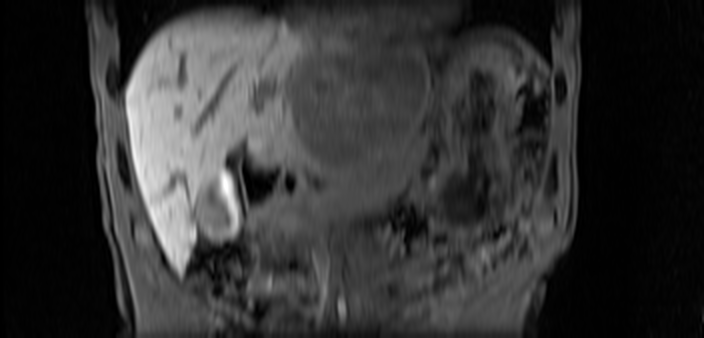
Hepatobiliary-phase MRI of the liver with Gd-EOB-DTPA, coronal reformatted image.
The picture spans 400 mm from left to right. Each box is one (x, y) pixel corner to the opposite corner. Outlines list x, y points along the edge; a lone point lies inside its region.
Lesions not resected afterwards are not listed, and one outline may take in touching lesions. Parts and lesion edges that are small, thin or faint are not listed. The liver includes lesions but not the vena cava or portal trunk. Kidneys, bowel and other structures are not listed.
{"liver": "outline 192,11 259,11 301,32 408,37 429,54 421,61 431,98 405,146 364,173 275,163 271,152 271,167 257,168 246,136 229,147 195,191 195,246 179,279 140,194 124,101 146,43", "lesion": "outline 351,42 424,53 419,61 431,98 419,107 416,131 387,131 394,142 370,142 365,151 373,157 339,168 310,157 292,130 284,85 296,77 297,58 336,53; 87 mm across on this slice; hypointense to the surrounding liver"}